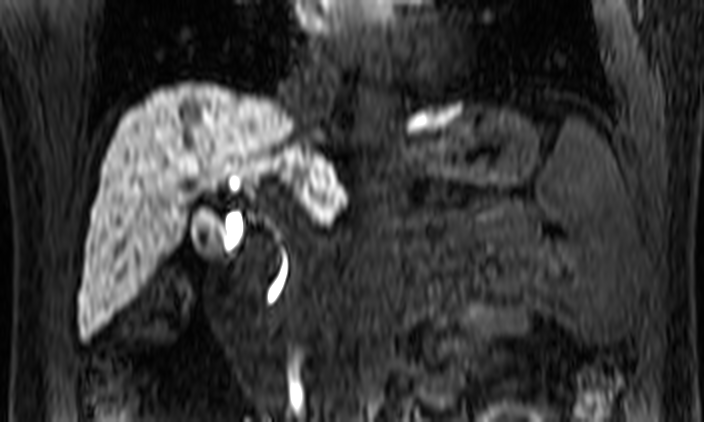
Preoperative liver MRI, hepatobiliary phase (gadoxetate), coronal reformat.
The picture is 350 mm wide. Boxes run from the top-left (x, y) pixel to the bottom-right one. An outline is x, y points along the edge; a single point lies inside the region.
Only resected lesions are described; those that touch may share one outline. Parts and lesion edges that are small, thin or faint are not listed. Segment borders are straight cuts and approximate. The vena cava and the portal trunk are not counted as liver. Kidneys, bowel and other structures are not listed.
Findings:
- Liver: outline 179,80 210,80 228,92 266,100 289,121 289,145 315,145 323,153 347,207 321,224 284,179 281,164 254,176 181,184 179,211 187,223 157,254 155,272 145,274 133,300 82,340 76,306 104,157 122,117 and outline 418,113 459,113 459,115 452,116 446,124 428,124 426,128 411,128 410,125
- Spleen: outline 572,117 605,141 635,226 635,296 619,332 606,341 581,333 560,298 550,292 551,285 568,280 578,252 572,226 545,212 542,203 544,165 560,139 560,129
This slice passes through no resected lesion.